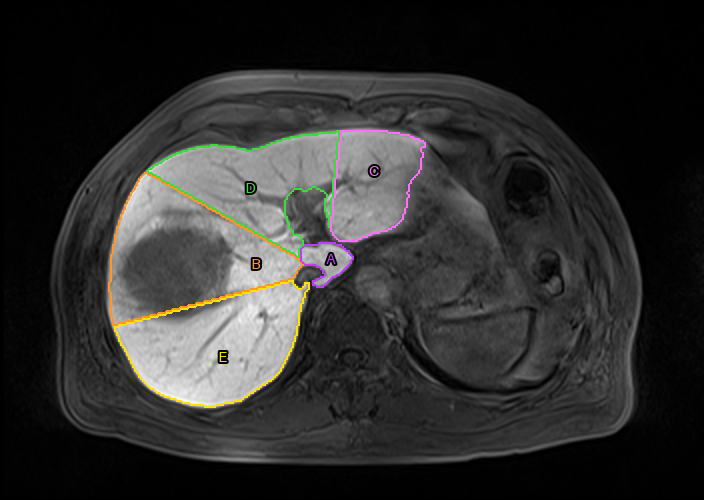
Preoperative liver MRI, hepatobiliary phase (gadoxetate), axial slice, with lettered outlines.
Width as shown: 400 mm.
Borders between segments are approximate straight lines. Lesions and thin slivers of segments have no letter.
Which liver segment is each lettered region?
A: segment 1
B: segment 8
C: segment 3
D: segment 4
E: segment 7